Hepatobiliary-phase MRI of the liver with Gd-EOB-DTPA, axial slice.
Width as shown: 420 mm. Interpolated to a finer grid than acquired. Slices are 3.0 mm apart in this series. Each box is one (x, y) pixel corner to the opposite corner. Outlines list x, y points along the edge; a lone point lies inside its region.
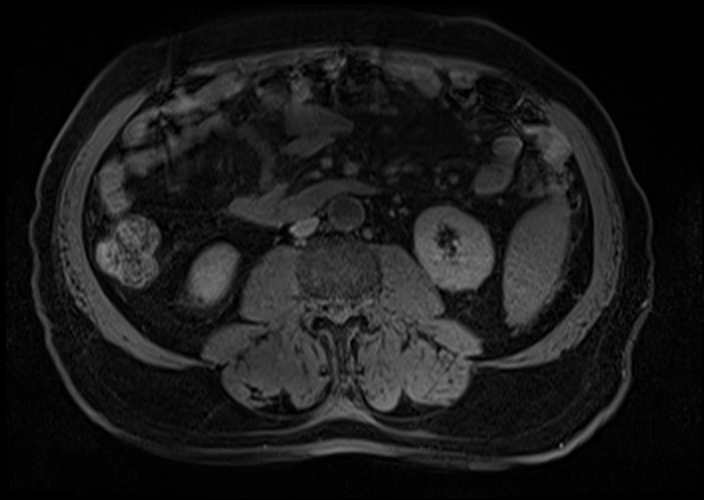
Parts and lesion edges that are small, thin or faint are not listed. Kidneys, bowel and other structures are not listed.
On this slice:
- Spleen: (504, 200) to (571, 323)